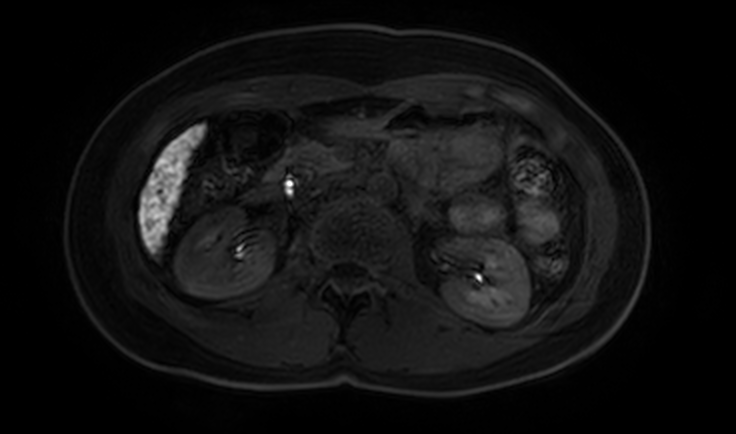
Hepatobiliary-phase MRI of the liver with Gd-EOB-DTPA, axial image.
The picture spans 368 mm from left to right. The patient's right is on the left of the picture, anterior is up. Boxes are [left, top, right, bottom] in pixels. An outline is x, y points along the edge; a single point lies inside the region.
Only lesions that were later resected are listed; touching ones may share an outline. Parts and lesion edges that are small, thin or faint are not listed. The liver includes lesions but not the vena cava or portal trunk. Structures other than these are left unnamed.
The liver lies at outline 200,126 203,126 201,137 189,152 185,175 169,214 167,229 161,238 161,245 152,255 144,243 138,217 138,206 148,176 154,167 154,160 168,142. The right back muscle group (paraspinal) occupies outline 286,284 297,284 301,293 307,294 307,305 312,310 329,312 339,324 335,345 321,361 252,363 216,347 194,329 196,320 243,320. Left back muscle group (paraspinal): outline 392,300 447,316 468,332 489,340 491,351 483,361 447,369 380,369 370,365 350,345 352,324 362,312 389,316.
No lesion that was later resected is cut by this slice.